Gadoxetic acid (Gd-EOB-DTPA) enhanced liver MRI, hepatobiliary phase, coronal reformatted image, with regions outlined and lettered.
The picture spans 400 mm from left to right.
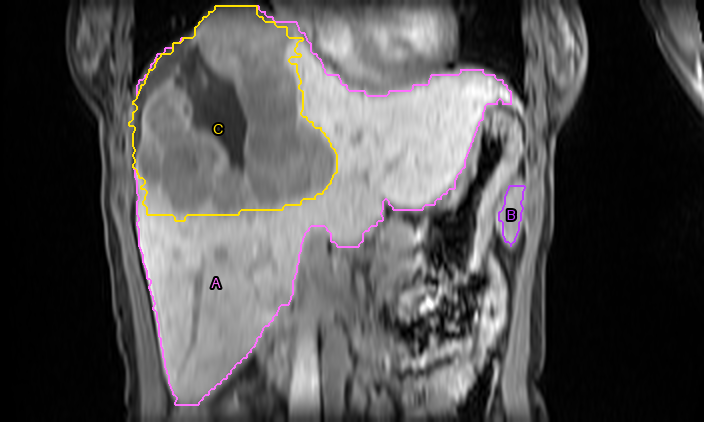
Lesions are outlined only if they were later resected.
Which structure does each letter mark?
A: liver
B: spleen
C: focal liver lesion (later resected)